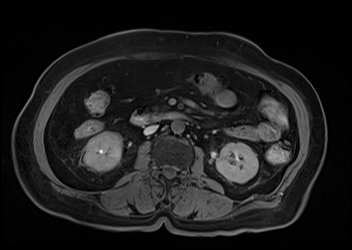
Preoperative liver MRI, hepatobiliary phase (gadoxetate), axial slice.
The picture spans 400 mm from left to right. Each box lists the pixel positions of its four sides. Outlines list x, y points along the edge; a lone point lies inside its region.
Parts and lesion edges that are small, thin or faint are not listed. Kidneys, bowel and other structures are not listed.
The right paraspinal musculature is seen at outline (137, 182) (146, 182) (149, 186) (156, 186) (160, 189) (152, 211) (142, 213) (133, 204) (128, 204) (126, 208) (129, 211) (126, 214) (119, 213) (101, 202) (100, 199) (104, 193). The left paraspinal musculature occupies outline (186, 187) (217, 194) (228, 199) (231, 204) (230, 211) (224, 215) (209, 219) (199, 219) (199, 214) (196, 211) (187, 215) (177, 213) (175, 211) (175, 205) (171, 201) (171, 189).